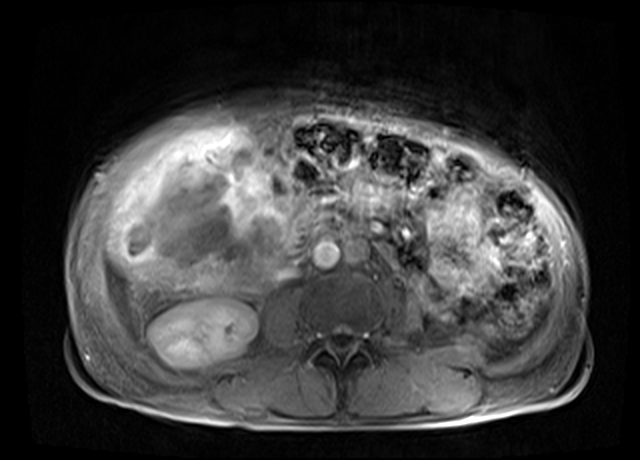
Gadoxetic acid (Gd-EOB-DTPA) enhanced liver MRI, hepatobiliary phase, transverse slice.
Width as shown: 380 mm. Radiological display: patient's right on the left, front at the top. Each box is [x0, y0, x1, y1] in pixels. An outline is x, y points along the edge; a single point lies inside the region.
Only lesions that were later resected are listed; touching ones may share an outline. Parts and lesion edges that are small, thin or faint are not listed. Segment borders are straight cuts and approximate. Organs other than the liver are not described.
Segment V (right anterior section, inferior) occupies [112, 126, 297, 227]. Segment VI (right posterior section, inferior): [104, 214, 299, 295]. The hepatic lesion is seen at [122, 130, 299, 295], in segments V and VI, longest diameter 103 mm here.